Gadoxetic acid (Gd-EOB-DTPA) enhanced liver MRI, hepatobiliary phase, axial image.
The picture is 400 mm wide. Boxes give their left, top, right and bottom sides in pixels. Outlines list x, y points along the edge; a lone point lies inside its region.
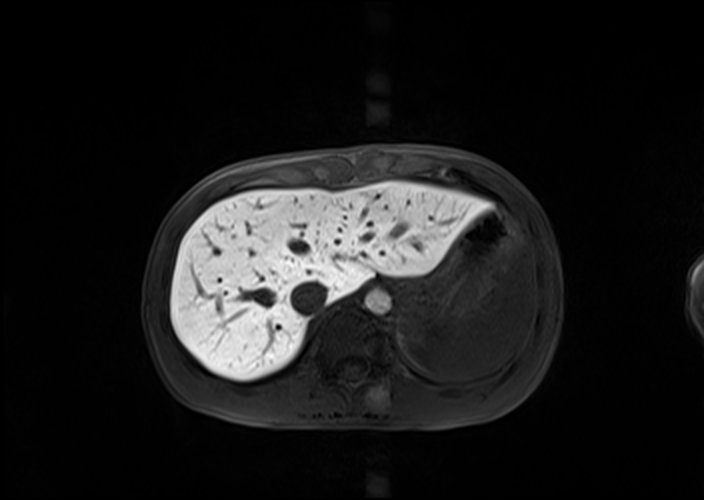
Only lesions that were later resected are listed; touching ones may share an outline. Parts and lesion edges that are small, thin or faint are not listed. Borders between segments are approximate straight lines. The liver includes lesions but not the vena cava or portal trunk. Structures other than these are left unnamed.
{"liver": "left=172, top=180, right=493, bottom=379", "spleen": "outline (512, 276) (521, 276) (525, 284) (525, 307) (507, 355) (483, 371) (459, 375) (438, 373) (422, 363) (410, 344) (443, 342) (460, 328) (475, 324) (502, 301)"}
No lesion that was later resected is cut by this slice.